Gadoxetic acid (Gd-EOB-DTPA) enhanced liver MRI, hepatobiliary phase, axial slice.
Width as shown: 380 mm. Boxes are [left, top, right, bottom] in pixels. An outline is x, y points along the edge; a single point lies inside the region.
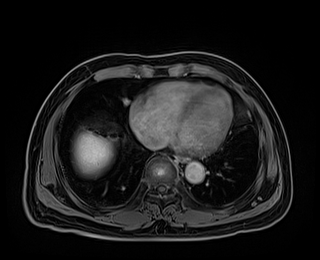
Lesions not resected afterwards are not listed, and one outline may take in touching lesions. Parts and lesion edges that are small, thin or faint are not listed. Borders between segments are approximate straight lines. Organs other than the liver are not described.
Segment VII is seen at (91, 162). Segment VIII lies at (85, 141).